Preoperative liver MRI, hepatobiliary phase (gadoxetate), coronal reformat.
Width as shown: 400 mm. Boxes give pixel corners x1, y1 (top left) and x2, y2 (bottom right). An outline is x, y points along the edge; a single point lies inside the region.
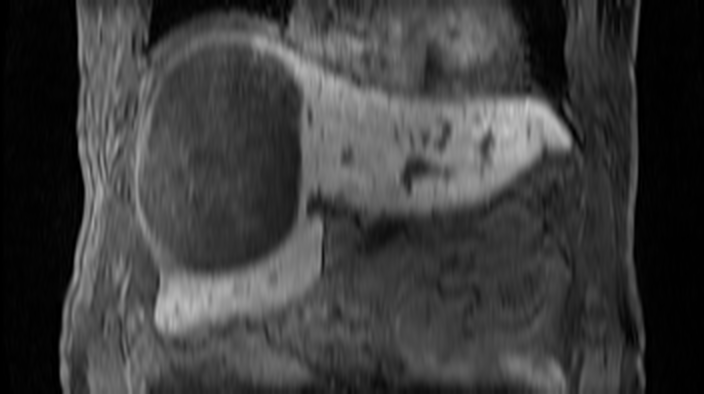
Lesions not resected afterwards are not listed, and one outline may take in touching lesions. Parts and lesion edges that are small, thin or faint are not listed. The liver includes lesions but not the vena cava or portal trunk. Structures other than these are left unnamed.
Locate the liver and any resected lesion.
The liver lies at outline 229,6 270,18 287,49 354,80 357,92 427,105 491,92 548,99 569,146 546,142 537,164 483,196 482,208 391,214 309,196 323,232 306,294 266,313 207,319 202,338 163,338 154,324 160,272 134,207 138,118 158,72 158,38. Hepatic lesion: x1=138 y1=43 x2=305 y2=282, 145 mm across on this slice, hypointense relative to the liver.